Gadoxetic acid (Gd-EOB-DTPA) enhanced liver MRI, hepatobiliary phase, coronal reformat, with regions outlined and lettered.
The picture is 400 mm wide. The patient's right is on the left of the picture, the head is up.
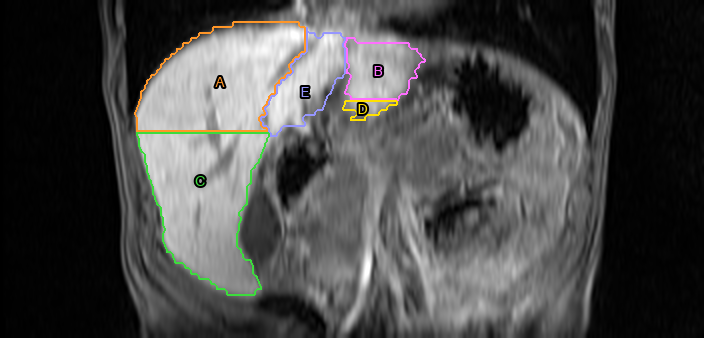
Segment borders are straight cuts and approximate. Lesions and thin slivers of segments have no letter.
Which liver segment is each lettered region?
A: S8
B: S2
C: S5
D: S3
E: S4